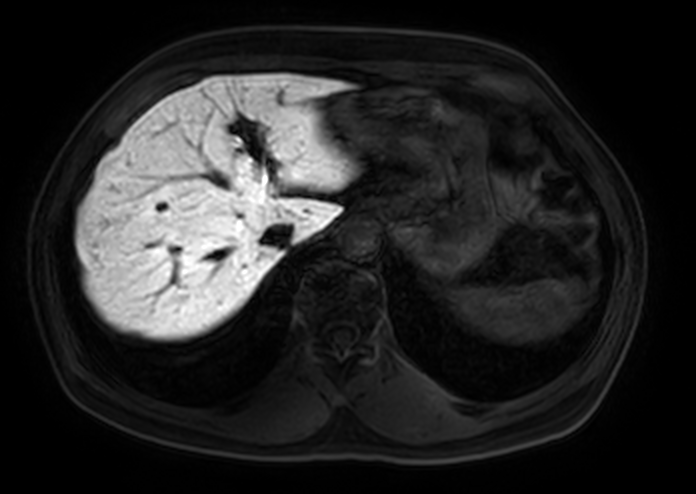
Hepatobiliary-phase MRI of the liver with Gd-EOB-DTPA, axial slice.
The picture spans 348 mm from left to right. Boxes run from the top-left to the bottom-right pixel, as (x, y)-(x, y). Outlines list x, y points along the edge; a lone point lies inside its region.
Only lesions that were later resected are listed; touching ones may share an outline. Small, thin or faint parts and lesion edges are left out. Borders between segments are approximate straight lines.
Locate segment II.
Outline (276, 72) (361, 88) (346, 89) (341, 95) (324, 93) (305, 102) (321, 112) (324, 136) (357, 152) (361, 171) (351, 187) (294, 197) (278, 185) (274, 175) (278, 158) (268, 143) (268, 126) (238, 111) (230, 85) (230, 78).
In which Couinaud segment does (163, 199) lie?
Segment VIII.
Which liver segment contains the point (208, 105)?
Segment IV.
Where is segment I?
(272, 196)-(343, 245).
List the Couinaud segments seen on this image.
Segments I, II, IV, VII and VIII.